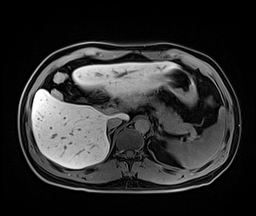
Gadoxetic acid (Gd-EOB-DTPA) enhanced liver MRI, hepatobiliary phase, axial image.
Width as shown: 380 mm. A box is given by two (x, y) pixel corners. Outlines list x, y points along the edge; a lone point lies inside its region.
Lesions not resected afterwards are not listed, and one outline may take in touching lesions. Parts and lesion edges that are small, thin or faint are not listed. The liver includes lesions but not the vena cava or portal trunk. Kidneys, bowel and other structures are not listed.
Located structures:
- Liver: (32, 89)-(128, 168) and (71, 62)-(188, 96)
- Spleen: outline (222, 107) (224, 108) (224, 136) (222, 142) (219, 145) (215, 152) (200, 165) (195, 167) (184, 166) (169, 147) (169, 142) (178, 140) (185, 143) (200, 138) (212, 126) (219, 121) (219, 110)
No resected lesion lies on this slice.